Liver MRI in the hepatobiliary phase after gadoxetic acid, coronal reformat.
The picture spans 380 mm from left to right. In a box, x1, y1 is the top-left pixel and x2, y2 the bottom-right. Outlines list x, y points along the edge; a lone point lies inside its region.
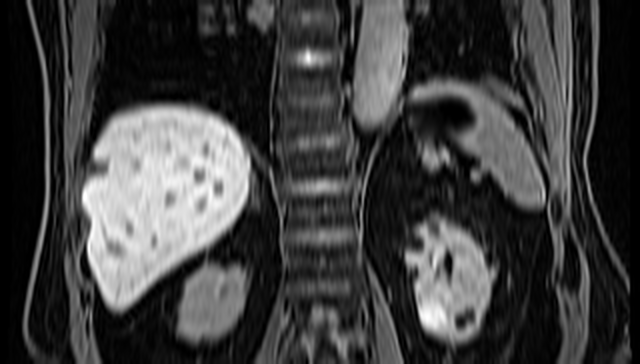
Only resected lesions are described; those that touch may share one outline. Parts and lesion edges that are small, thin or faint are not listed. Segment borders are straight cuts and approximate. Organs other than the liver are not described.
Segment VI is seen at outline 97,166 249,167 247,175 251,180 247,200 220,242 198,257 189,257 182,267 175,267 172,272 159,277 125,312 110,312 88,261 90,223 88,213 80,205 90,168. Segment VII: outline 141,106 188,106 191,111 218,116 233,127 237,137 241,137 251,165 99,166 92,150 98,145 98,137 117,116 130,116.
This slice passes through no resected lesion.